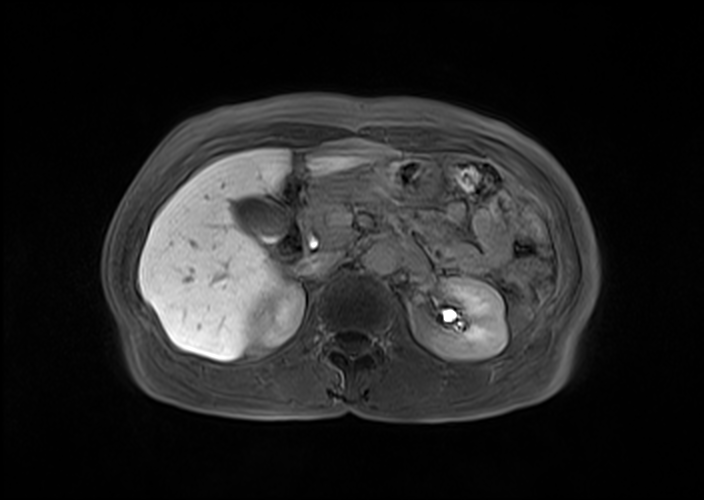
Gadoxetic acid (Gd-EOB-DTPA) enhanced liver MRI, hepatobiliary phase, axial slice.
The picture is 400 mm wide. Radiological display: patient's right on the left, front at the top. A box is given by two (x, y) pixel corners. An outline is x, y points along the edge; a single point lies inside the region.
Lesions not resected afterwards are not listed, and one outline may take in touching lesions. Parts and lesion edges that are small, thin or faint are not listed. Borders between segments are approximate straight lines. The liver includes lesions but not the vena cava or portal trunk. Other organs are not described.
The liver occupies outline (254, 150) (285, 150) (289, 156) (285, 173) (269, 191) (225, 199) (233, 229) (240, 236) (253, 240) (265, 252) (277, 279) (245, 314) (245, 347) (241, 355) (220, 361) (197, 351) (188, 351) (172, 341) (158, 312) (140, 291) (140, 268) (150, 230) (176, 192) (212, 162) and outline (332, 156) (353, 156) (361, 158) (361, 161) (347, 169) (336, 169) (325, 175) (314, 175) (310, 171) (310, 160). The right paraspinal musculature is seen at (288, 379). The left paraspinal musculature lies at (413, 385).
This slice passes through no resected lesion.